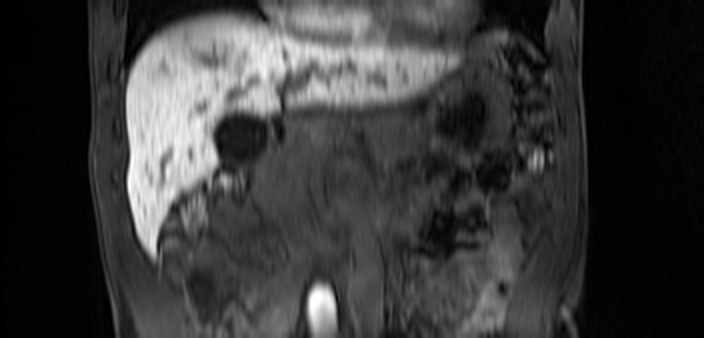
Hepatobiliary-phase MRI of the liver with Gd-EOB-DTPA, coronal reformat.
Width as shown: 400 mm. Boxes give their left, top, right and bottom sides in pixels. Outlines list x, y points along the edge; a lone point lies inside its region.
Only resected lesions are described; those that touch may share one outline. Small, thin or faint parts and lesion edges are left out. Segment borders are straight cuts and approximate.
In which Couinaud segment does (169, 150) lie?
Segment V.
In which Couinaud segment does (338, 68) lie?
Segment II.
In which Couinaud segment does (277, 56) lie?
Segment IV.
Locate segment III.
Outline (288, 95) (409, 95) (409, 98) (397, 99) (394, 105) (287, 105).
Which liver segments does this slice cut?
Segments II, III, IV, V and VIII.